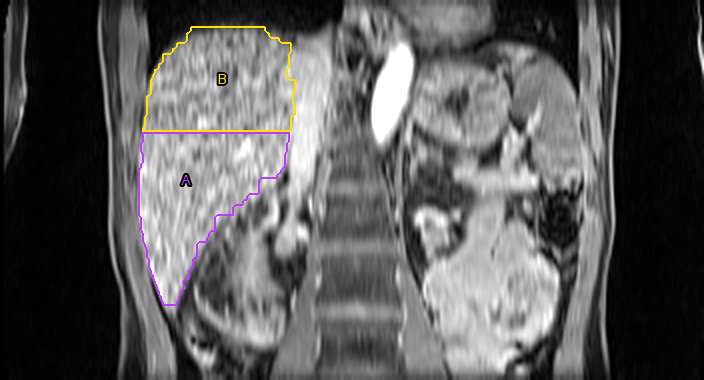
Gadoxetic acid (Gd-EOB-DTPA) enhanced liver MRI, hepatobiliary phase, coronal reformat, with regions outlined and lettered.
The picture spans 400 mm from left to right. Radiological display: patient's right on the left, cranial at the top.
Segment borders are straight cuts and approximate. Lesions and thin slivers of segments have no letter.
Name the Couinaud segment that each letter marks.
A: segment V
B: segment VIII